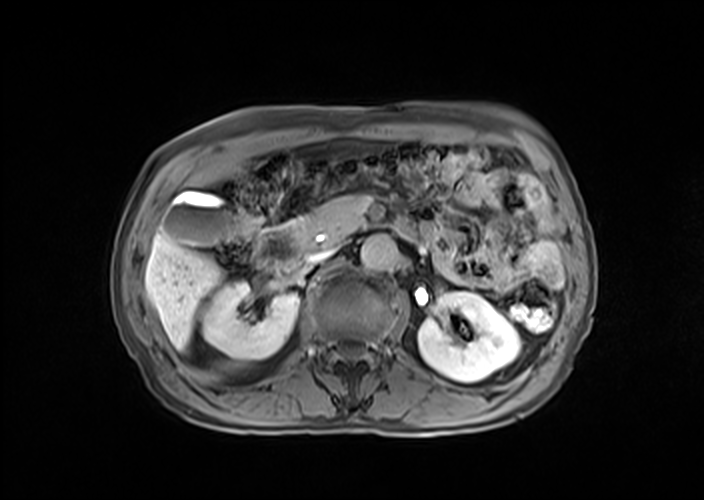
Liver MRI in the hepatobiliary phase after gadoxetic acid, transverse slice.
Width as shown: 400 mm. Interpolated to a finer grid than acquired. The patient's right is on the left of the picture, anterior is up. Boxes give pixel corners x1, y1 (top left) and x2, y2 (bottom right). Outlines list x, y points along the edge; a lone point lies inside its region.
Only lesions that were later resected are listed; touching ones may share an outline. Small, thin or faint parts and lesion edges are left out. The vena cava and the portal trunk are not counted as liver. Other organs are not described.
The liver occupies box x1=146 y1=234 x2=217 y2=347 and point (222, 170). The right paraspinal musculature lies at x1=216 y1=374 x2=345 y2=419. Left paraspinal musculature: x1=360 y1=372 x2=487 y2=421.
No lesion that was later resected is cut by this slice.